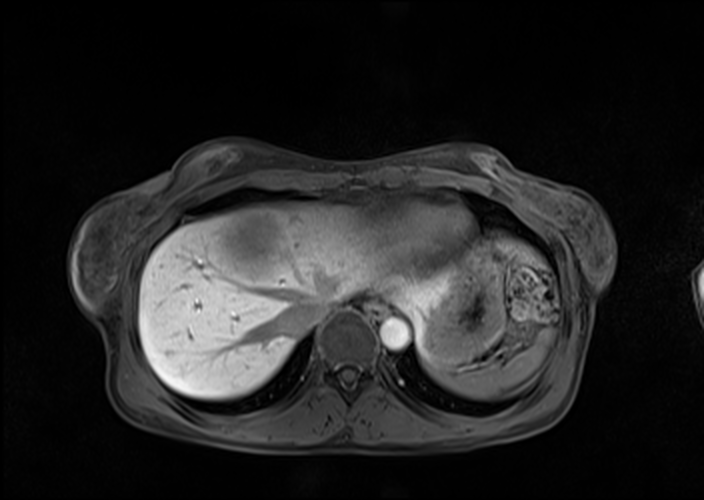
Gadoxetic acid (Gd-EOB-DTPA) enhanced liver MRI, hepatobiliary phase, axial slice.
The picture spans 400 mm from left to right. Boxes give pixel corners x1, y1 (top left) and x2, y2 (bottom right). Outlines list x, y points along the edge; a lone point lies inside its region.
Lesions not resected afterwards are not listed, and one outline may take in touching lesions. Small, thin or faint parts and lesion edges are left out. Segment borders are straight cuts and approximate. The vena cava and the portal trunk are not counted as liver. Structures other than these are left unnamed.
The liver is seen at outline 254,210 291,212 303,214 304,218 331,218 359,226 367,234 371,246 367,267 359,281 349,289 322,285 293,296 291,307 263,330 266,336 295,338 293,351 251,391 235,399 198,399 172,391 154,373 156,370 150,365 140,341 140,284 146,262 184,226 231,218 and point (427, 297). The spleen is seen at outline 530,348 541,348 541,357 521,381 508,383 507,387 490,391 489,395 470,395 469,391 458,389 456,376 481,372 482,368 503,368 508,360. The liver lesion is seen at outline 256,210 271,212 275,219 283,224 287,241 283,249 271,259 242,263 228,247 226,236 234,224, located in segment 4, 35 mm across on this slice, darker than the surrounding parenchyma.